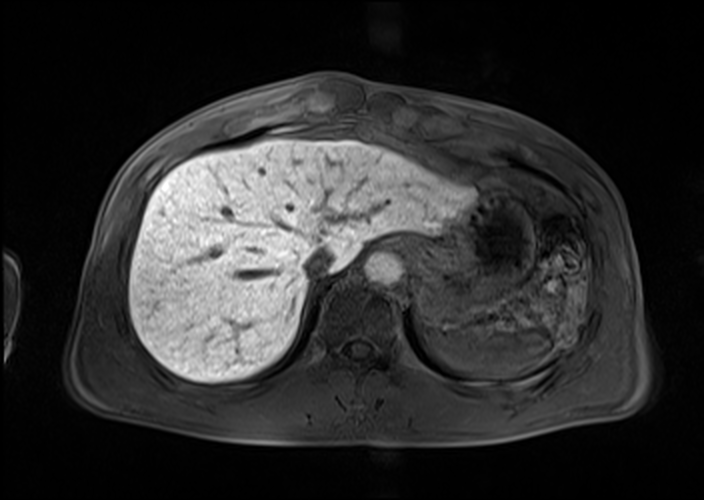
Preoperative liver MRI, hepatobiliary phase (gadoxetate), axial image.
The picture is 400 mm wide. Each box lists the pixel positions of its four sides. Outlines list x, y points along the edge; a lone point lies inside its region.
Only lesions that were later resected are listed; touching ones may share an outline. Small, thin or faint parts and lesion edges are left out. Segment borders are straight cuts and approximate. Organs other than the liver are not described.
Segment 1 lies at outline (324, 232) (343, 232) (361, 242) (359, 255) (337, 273) (328, 273) (334, 256) (328, 255) (323, 247) (314, 243). Segment 2: outline (344, 138) (381, 144) (450, 182) (464, 188) (473, 186) (477, 190) (477, 199) (463, 219) (441, 237) (420, 237) (413, 231) (394, 231) (362, 243) (343, 231) (328, 231) (326, 140). Segment 4: outline (276, 138) (325, 140) (327, 231) (315, 241) (186, 161) (204, 152) (229, 150). Segment 7 occupies outline (278, 272) (303, 274) (307, 295) (293, 341) (281, 359) (259, 375) (250, 375) (241, 381) (192, 381) (180, 377) (166, 369) (144, 347) (132, 325) (128, 286) (221, 280). Segment 8 occupies outline (184, 160) (313, 242) (319, 251) (305, 262) (305, 271) (128, 285) (132, 248) (144, 215) (144, 204) (160, 178).